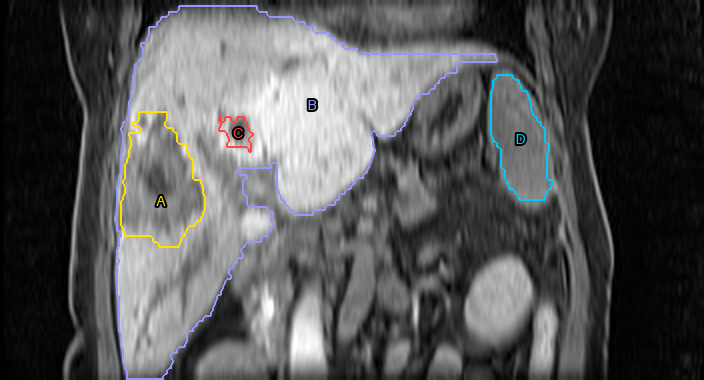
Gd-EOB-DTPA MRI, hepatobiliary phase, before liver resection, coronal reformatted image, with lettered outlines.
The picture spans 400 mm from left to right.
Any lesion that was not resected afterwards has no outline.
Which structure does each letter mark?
A: focal liver lesion (later resected)
B: liver
C: focal liver lesion (later resected)
D: spleen